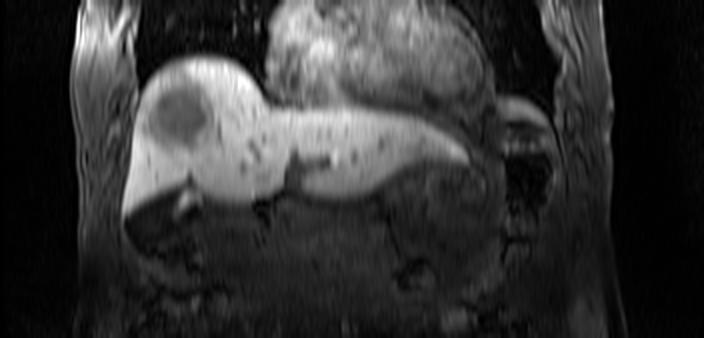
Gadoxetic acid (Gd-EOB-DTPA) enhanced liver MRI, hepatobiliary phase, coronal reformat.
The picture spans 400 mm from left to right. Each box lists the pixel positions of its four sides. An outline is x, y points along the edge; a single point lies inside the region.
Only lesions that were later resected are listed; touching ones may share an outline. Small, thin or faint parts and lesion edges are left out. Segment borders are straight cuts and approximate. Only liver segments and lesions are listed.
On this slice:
- S2: (389, 131)
- S3: (359, 169)
- S4: (241, 149)
- S5: (141, 183)
- S8: (164, 134)
- Focal liver lesion: left=148, top=85, right=211, bottom=147; located in S8; longest diameter 40 mm here; darker than the surrounding parenchyma